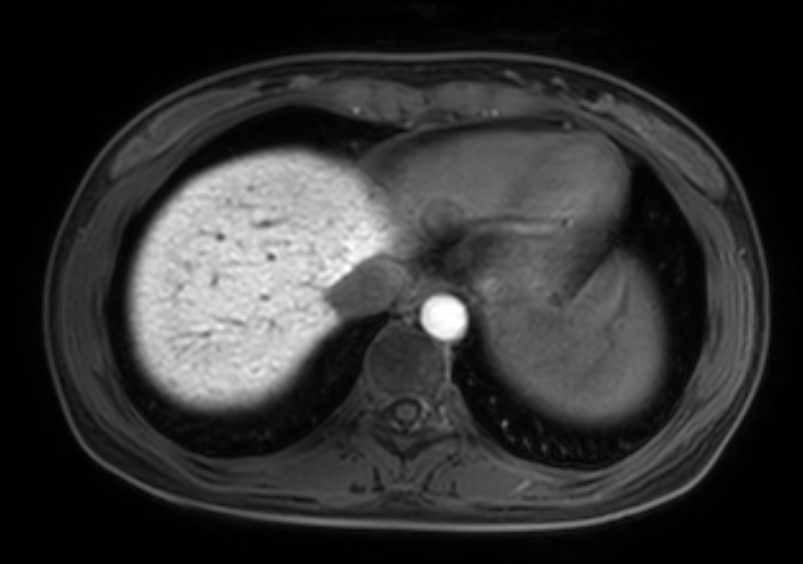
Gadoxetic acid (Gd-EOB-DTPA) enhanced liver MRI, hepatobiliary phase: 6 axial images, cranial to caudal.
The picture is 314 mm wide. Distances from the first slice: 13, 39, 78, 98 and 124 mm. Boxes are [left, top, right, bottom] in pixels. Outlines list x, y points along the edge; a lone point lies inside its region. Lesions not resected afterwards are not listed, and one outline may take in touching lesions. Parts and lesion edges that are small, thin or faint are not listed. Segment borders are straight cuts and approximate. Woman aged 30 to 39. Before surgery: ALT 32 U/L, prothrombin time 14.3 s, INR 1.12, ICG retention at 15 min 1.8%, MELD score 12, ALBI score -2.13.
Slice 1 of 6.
Seen here: segments II, IV, VII and VIII.
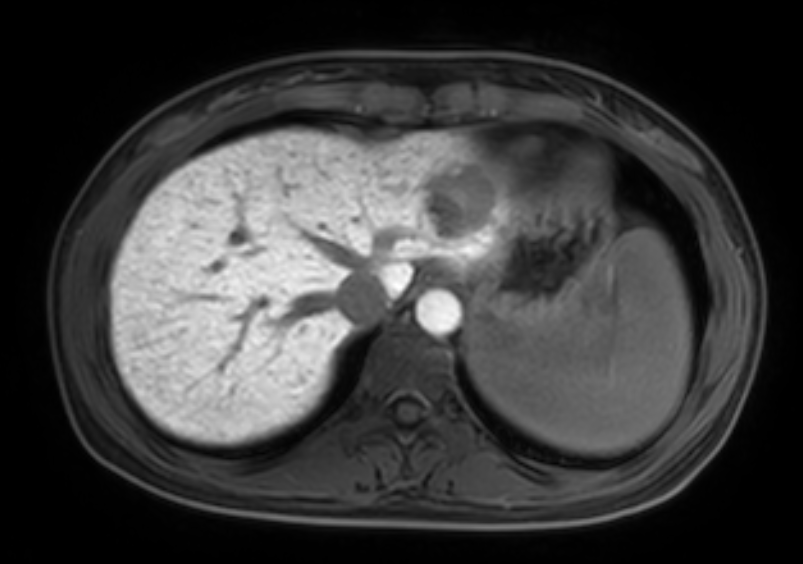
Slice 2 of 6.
Seen here: segments I, II, IV, VII and VIII. Hepatic lesion at [423, 160, 500, 239], located in segment II, 32 mm across on this slice, hypointense relative to the liver.
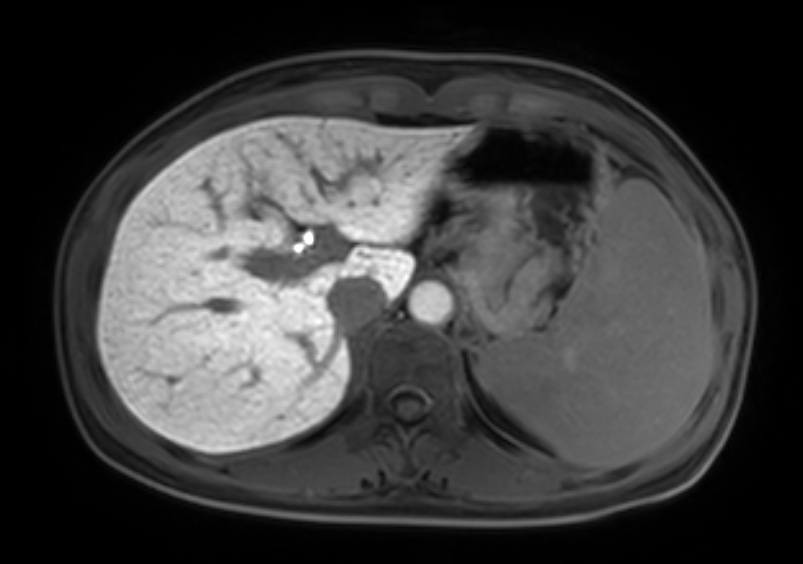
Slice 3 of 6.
Seen here: segments I, III, IV, VII and VIII.
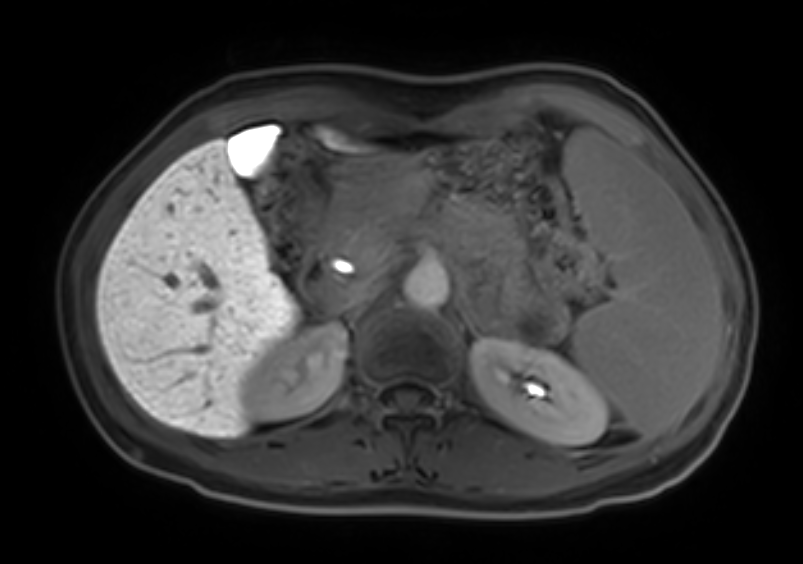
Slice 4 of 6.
Seen here: segments V and VI.
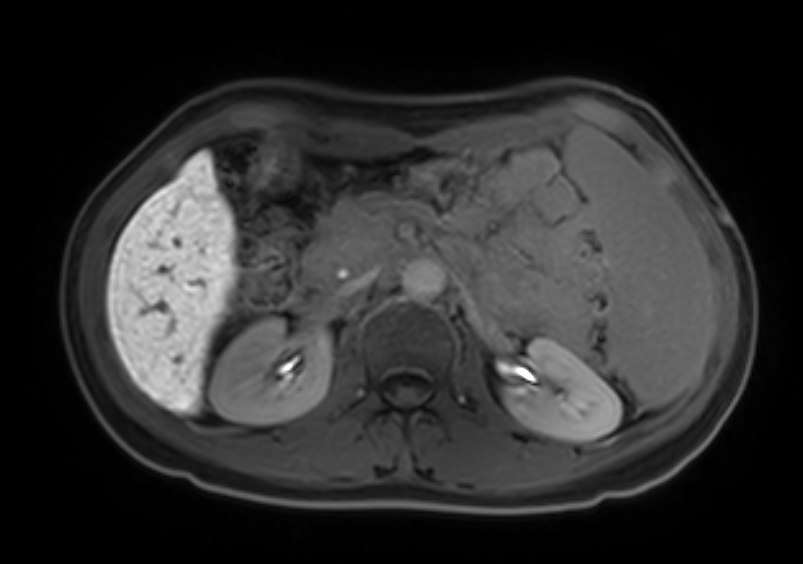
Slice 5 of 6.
Seen here: segments V and VI.
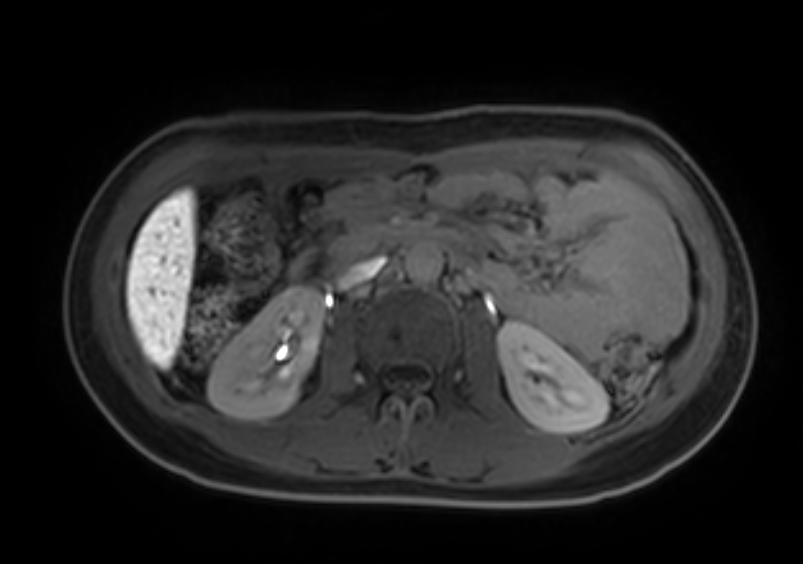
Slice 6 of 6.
Seen here: the liver.
Impression: hepatic lesion in segment II, up to 32 mm across; later resected. Pathology after resection: hepatocellular carcinoma. Non-tumoral liver on pathology: fibrosis or cirrhosis.
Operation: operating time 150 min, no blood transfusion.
Outcome: post-hepatectomy liver failure, grade B/C.